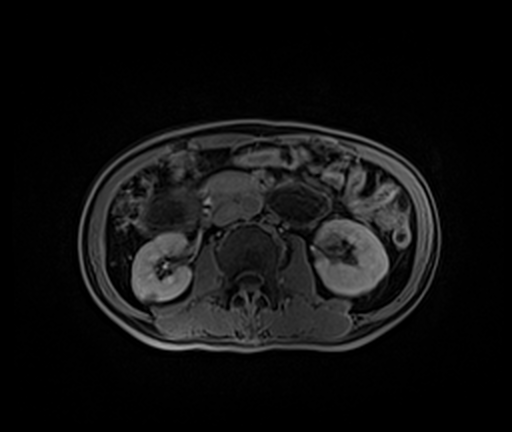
Gd-EOB-DTPA MRI, hepatobiliary phase, before liver resection, axial image.
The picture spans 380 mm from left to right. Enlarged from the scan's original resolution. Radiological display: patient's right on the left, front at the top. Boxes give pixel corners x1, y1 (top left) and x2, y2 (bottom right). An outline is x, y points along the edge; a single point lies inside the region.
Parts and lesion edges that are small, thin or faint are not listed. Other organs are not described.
The right paraspinal muscle group is seen at outline 210,296 217,300 217,305 222,310 231,310 234,306 239,306 243,310 245,323 241,335 166,335 156,327 156,320 160,316 185,312 186,308 191,308. The left paraspinal muscle group lies at outline 294,294 301,294 310,306 345,312 351,320 349,331 341,339 260,337 256,331 256,316 260,308 275,310 280,300.